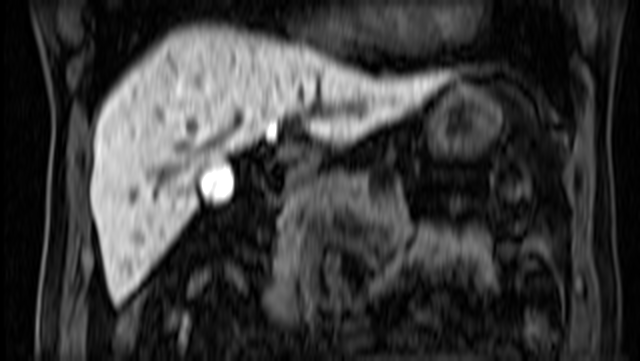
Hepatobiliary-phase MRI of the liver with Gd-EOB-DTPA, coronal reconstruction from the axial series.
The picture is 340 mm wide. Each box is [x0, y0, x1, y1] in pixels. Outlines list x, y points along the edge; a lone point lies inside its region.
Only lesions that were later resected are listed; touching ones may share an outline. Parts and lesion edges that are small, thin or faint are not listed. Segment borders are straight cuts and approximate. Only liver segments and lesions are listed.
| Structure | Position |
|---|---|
| S2 | (340, 93) |
| S3 | (331, 132) |
| S4 | (276, 81) |
| S5 | (140, 205) |
| S8 | (182, 100) |
No lesion that was later resected is cut by this slice.